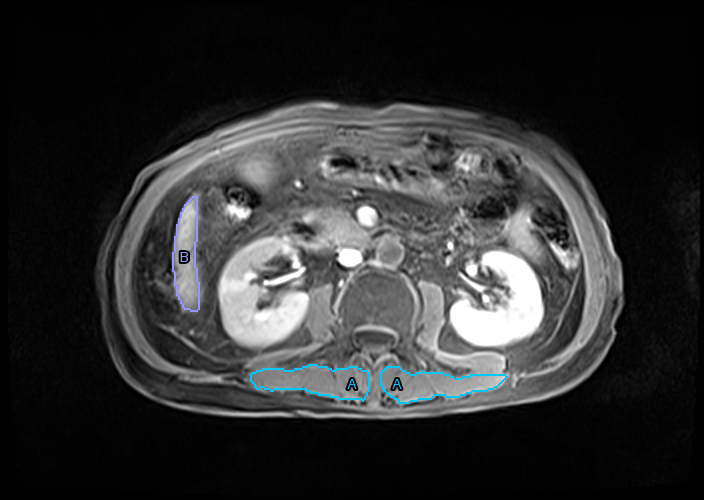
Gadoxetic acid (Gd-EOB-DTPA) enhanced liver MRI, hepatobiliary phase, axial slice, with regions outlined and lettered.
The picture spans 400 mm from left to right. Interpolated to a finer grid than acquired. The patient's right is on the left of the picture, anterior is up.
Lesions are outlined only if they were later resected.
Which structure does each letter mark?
A: paraspinal musculature
B: liver